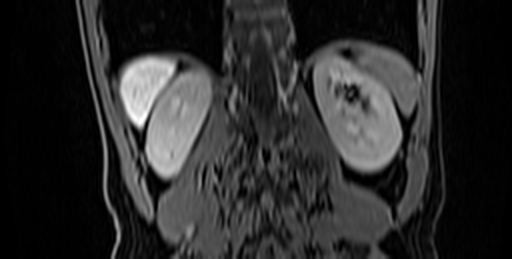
Hepatobiliary-phase MRI of the liver with Gd-EOB-DTPA, coronal reformatted image.
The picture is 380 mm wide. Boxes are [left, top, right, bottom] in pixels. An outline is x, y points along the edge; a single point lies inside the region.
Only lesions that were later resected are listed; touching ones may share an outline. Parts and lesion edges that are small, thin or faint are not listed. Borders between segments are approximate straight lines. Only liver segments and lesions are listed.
Segment VI lies at (138, 107). Segment VII lies at (145, 77).
This slice passes through no resected lesion.